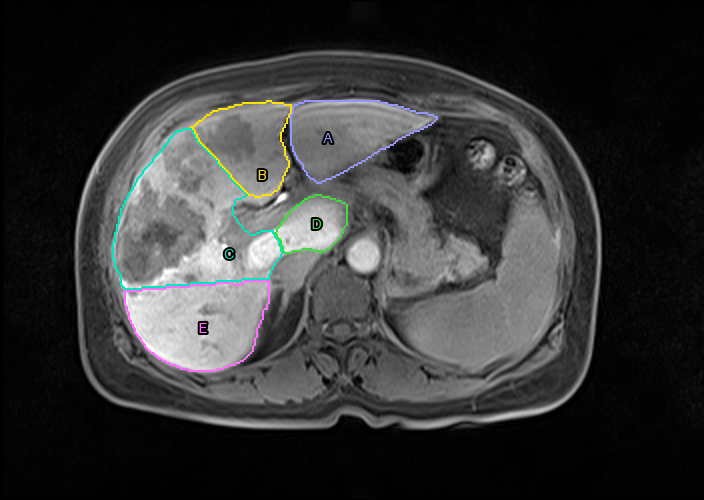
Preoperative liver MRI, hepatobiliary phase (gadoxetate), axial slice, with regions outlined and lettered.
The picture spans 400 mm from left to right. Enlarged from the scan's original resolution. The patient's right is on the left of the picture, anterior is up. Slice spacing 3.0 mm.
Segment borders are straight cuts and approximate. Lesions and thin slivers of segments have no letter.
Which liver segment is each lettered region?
A: segment III
B: segment IV
C: segment V
D: segment I
E: segment VI